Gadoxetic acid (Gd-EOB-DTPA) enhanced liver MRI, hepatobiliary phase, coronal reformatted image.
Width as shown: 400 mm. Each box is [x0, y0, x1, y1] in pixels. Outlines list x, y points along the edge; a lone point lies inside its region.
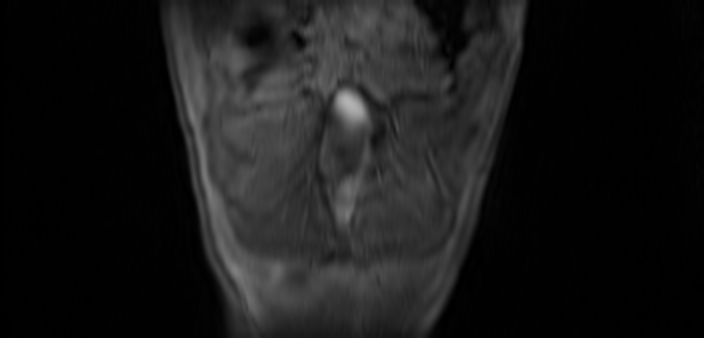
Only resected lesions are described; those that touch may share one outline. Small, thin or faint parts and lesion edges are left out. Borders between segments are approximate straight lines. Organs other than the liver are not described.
On this slice:
- Segment II: (354, 109)
This slice passes through no resected lesion.